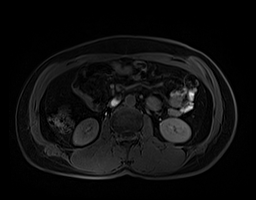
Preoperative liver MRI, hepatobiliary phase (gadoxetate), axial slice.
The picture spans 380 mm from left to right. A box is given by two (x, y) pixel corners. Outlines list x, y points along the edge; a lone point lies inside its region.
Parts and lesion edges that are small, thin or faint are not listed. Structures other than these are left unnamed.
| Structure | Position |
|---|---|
| right back muscle group (paraspinal) | outline (116, 146) (120, 147) (125, 152) (125, 157) (124, 160) (123, 158) (120, 157) (120, 165) (113, 170) (86, 171) (76, 167) (71, 162) (71, 156) (75, 151) (87, 150) (92, 152) (99, 148) (110, 147) (111, 152) |
| left back muscle group (paraspinal) | outline (147, 143) (152, 144) (160, 151) (170, 148) (181, 149) (185, 152) (185, 158) (183, 162) (169, 170) (161, 172) (152, 170) (143, 172) (138, 170) (132, 165) (132, 149) (138, 147) (141, 154) (145, 144) |